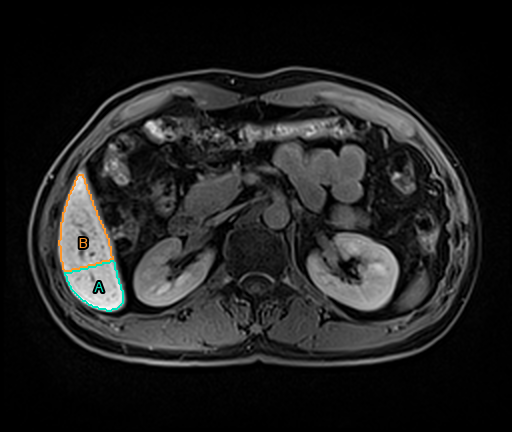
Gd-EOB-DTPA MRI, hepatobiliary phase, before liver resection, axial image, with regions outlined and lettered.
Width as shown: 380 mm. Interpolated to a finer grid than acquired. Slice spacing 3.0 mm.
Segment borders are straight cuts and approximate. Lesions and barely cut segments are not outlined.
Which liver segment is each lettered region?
A: segment 6
B: segment 5